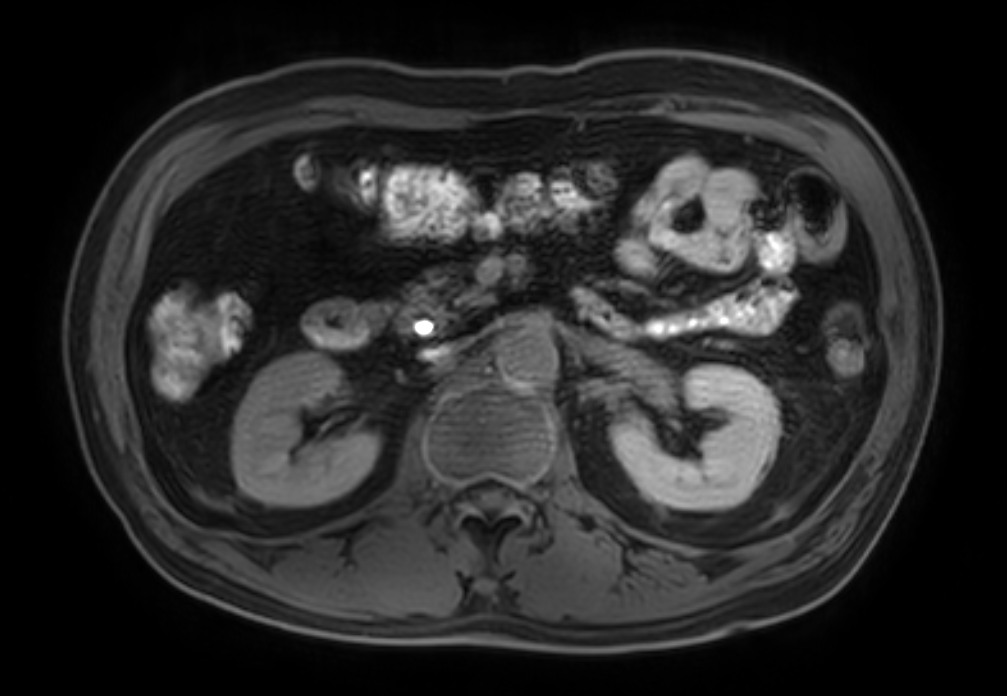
Liver MRI in the hepatobiliary phase after gadoxetic acid, axial image.
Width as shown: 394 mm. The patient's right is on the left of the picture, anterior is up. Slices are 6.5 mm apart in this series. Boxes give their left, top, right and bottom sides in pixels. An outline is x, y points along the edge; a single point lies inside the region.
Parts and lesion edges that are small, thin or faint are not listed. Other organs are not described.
{"right paraspinal muscle group": "left=273, top=506, right=481, bottom=616", "left paraspinal muscle group": "left=501, top=506, right=706, bottom=619"}